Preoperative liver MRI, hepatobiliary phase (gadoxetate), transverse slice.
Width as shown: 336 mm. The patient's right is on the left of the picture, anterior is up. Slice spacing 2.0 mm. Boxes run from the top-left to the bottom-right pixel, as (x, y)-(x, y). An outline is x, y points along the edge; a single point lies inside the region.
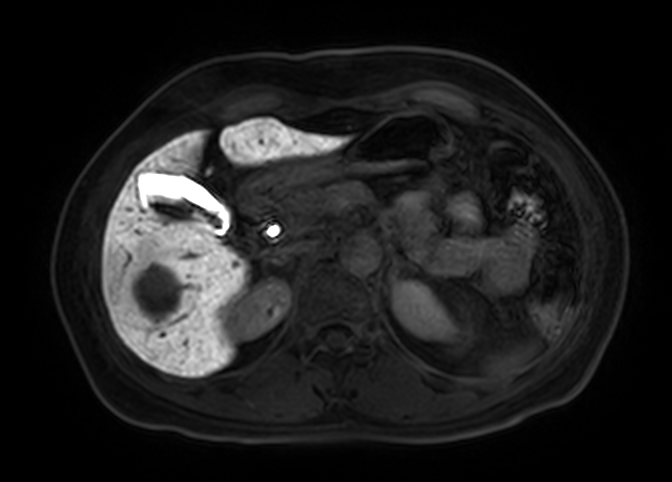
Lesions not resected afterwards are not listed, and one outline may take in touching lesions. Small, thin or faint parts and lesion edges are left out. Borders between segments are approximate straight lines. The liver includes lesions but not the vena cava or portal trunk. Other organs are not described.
The liver is seen at outline (200, 130) (205, 132) (205, 143) (195, 175) (181, 169) (154, 167) (137, 176) (137, 201) (150, 220) (185, 224) (211, 236) (241, 266) (241, 283) (217, 314) (221, 333) (231, 350) (229, 359) (203, 375) (178, 375) (140, 357) (120, 335) (104, 293) (104, 238) (112, 210) (140, 162) and outline (252, 118) (273, 118) (300, 132) (341, 138) (341, 143) (311, 155) (284, 155) (253, 163) (234, 161) (222, 149) (220, 136) (226, 128). The spleen is seen at outline (530, 342) (537, 342) (541, 346) (541, 351) (535, 359) (528, 361) (523, 367) (516, 367) (501, 373) (484, 373) (480, 369) (480, 364) (484, 360) (492, 356) (503, 356) (522, 346) (527, 346). The liver lesion lies at outline (146, 264) (161, 264) (179, 280) (179, 305) (167, 317) (148, 317) (130, 295) (132, 276), lying in segment VI, extending into segment V, longest diameter 29 mm here, hypointense relative to the liver.